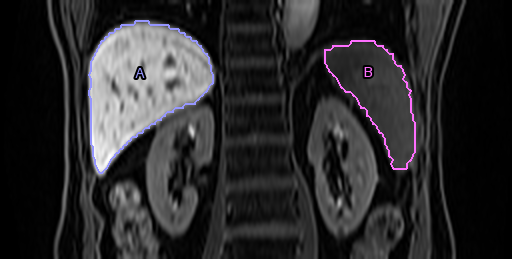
Hepatobiliary-phase MRI of the liver with Gd-EOB-DTPA, coronal reformatted image, with lettered outlines.
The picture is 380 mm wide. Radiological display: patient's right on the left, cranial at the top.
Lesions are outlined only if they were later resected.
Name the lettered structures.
A: liver
B: spleen